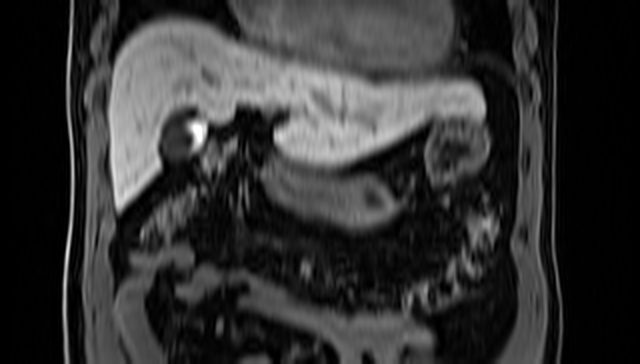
Gd-EOB-DTPA MRI, hepatobiliary phase, before liver resection, coronal reconstruction from the axial series.
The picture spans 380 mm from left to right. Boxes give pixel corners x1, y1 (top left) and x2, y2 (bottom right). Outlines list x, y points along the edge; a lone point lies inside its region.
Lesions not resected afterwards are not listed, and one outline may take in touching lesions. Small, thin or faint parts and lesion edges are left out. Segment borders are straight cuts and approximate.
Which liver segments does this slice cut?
S2, S3, S4, S5 and S8.
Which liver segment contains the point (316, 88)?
S2.
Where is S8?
Outline 159,15 187,16 167,36 179,51 173,64 165,67 175,72 179,82 173,87 171,104 159,112 153,125 109,126 104,107 112,84 110,72 116,64 114,56 120,54 131,35.
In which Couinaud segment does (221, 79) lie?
S4.